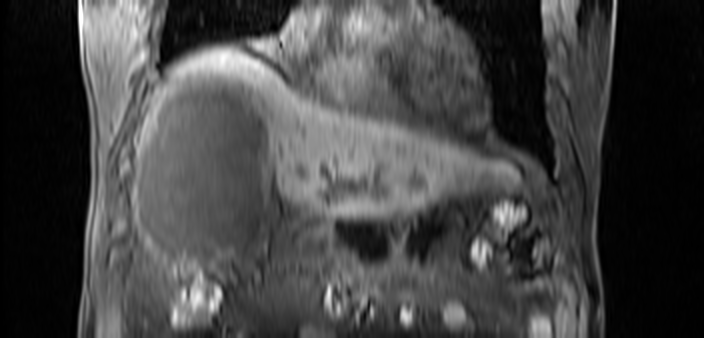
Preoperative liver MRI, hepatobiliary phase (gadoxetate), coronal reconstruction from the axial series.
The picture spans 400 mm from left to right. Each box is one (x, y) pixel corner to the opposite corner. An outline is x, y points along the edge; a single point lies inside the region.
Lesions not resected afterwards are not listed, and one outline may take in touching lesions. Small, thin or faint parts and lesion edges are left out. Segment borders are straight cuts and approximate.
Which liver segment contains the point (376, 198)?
Segment III (left lateral section, inferior).
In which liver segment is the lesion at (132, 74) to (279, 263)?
Segments V and VIII.
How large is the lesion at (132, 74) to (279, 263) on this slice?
About 109 mm.
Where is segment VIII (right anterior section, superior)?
Outline 201,42 238,42 251,58 262,58 275,70 275,179 132,178 138,172 134,157 138,146 136,138 148,114 144,107 152,91 162,83 162,70 184,48 198,48.
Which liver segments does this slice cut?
Segments II, III, IV, V and VIII.